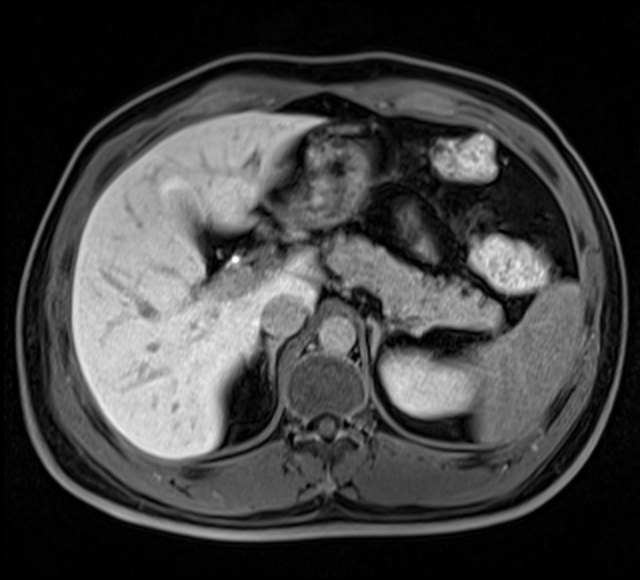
Gd-EOB-DTPA MRI, hepatobiliary phase, before liver resection, transverse slice.
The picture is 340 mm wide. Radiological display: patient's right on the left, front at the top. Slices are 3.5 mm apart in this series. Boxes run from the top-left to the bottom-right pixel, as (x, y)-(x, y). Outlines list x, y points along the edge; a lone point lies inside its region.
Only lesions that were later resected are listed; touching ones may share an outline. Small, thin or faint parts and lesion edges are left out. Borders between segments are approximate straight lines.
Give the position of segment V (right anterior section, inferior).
Outline (128, 168) (181, 208) (187, 237) (205, 266) (201, 283) (209, 295) (218, 300) (231, 300) (259, 290) (265, 300) (259, 319) (72, 315) (74, 272) (86, 222) (106, 188).
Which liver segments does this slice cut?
Segments I, III, IV, V and VI.
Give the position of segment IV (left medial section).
Outline (232, 114) (239, 114) (247, 126) (257, 150) (253, 159) (261, 178) (239, 225) (222, 225) (191, 205) (180, 207) (130, 167) (172, 134).
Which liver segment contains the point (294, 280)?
Segment I (caudate lobe).